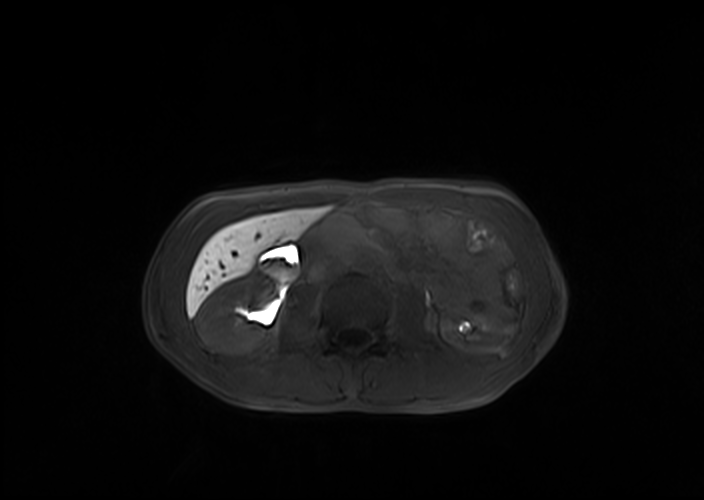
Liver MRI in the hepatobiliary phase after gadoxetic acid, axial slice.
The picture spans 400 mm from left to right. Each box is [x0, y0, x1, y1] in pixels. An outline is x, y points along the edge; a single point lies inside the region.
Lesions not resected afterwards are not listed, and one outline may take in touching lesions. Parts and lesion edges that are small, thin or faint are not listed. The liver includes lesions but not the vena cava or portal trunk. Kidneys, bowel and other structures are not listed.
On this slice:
- Liver: outline 324,204 333,206 327,215 310,225 297,239 276,243 262,251 249,271 226,277 205,296 191,319 186,315 186,284 190,270 208,240 240,220
- Right back muscle group (paraspinal): (287, 375)
- Left back muscle group (paraspinal): (427, 377)